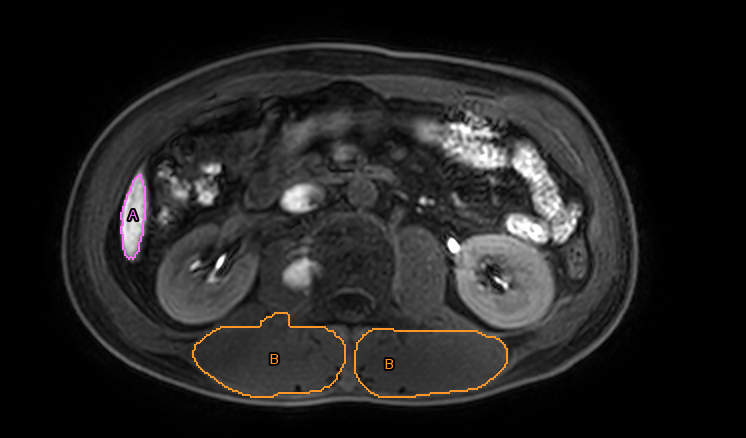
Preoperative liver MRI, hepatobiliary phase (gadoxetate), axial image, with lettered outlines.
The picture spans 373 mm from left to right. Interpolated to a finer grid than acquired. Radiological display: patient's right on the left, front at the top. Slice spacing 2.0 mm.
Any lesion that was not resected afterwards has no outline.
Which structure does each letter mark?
A: liver
B: paraspinal muscle group